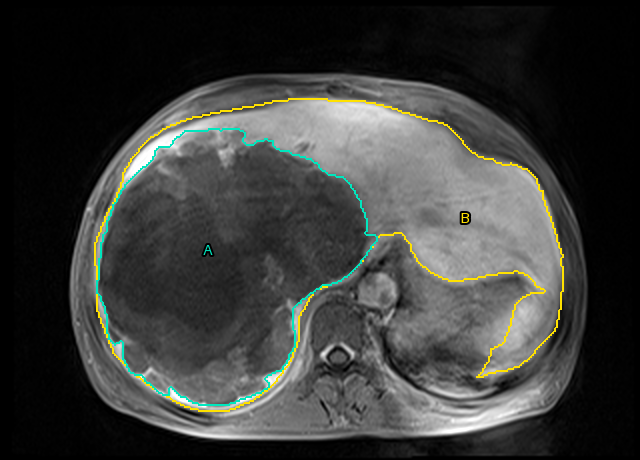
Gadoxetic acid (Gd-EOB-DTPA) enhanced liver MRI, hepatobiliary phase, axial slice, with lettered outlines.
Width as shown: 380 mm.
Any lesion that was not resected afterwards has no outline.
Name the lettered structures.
A: liver lesion (later resected)
B: liver